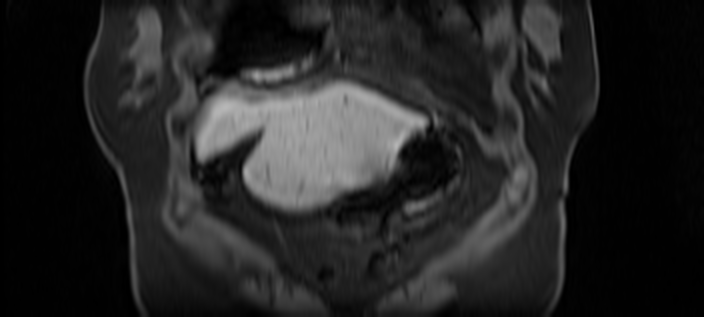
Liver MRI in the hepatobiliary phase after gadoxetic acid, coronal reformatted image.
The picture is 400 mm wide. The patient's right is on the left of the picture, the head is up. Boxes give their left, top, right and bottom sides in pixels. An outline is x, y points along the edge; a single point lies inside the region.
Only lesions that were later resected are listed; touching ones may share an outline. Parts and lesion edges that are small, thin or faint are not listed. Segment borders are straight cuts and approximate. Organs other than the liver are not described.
Segment 2 lies at outline (326, 85) (359, 85) (361, 90) (370, 90) (382, 100) (390, 100) (399, 110) (282, 110) (288, 95) (312, 95) (315, 90) (324, 90). Segment 3: outline (279, 111) (412, 111) (425, 117) (425, 125) (403, 138) (390, 168) (381, 168) (354, 189) (341, 189) (324, 205) (287, 210) (256, 194) (244, 178) (266, 122). Segment 4: outline (225, 90) (244, 95) (246, 100) (263, 100) (265, 95) (287, 95) (287, 99) (264, 126) (241, 136) (232, 147) (199, 152) (202, 122) (214, 96).